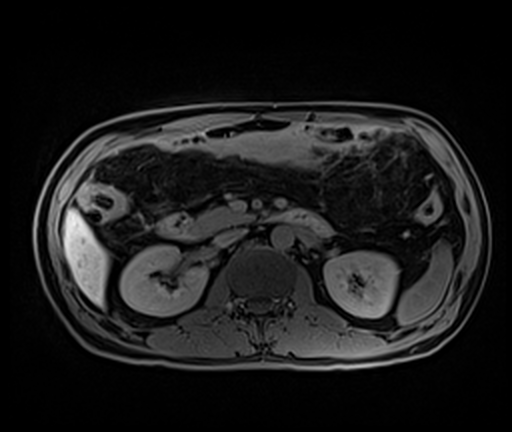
Preoperative liver MRI, hepatobiliary phase (gadoxetate), axial image.
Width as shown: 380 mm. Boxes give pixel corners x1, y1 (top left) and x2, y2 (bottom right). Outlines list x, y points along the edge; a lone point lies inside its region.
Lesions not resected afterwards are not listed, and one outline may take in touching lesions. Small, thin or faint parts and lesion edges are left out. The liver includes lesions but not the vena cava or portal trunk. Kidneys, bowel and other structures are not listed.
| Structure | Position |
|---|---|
| liver | x1=64 y1=210 x2=107 y2=305 |
| spleen | outline 442,246 451,248 451,277 445,293 423,317 411,323 400,323 396,319 398,302 422,279 |
| right paraspinal muscle group | x1=148 y1=318 x2=257 y2=357 |
| left paraspinal muscle group | x1=266 y1=318 x2=383 y2=355 |
No lesion that was later resected is cut by this slice.